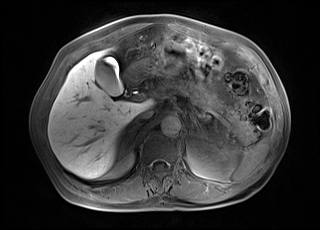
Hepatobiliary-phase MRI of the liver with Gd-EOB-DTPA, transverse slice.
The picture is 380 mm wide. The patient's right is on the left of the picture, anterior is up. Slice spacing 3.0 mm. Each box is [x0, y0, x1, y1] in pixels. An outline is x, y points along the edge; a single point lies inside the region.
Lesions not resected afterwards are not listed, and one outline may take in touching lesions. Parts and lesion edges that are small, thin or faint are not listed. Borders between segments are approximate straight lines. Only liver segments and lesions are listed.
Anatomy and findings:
- Segment I: [140, 100, 152, 110]
- Segment IV: outline 96,52 103,52 103,53 95,61 95,62 94,61 93,61 88,56 89,56 91,54 92,54 93,53 95,53
- Segment V: outline 87,57 95,63 95,85 106,93 115,102 122,101 139,104 141,110 137,114 133,117 50,116 52,106 69,72
- Segment VI: [48, 117, 132, 178]
This slice passes through no resected lesion.